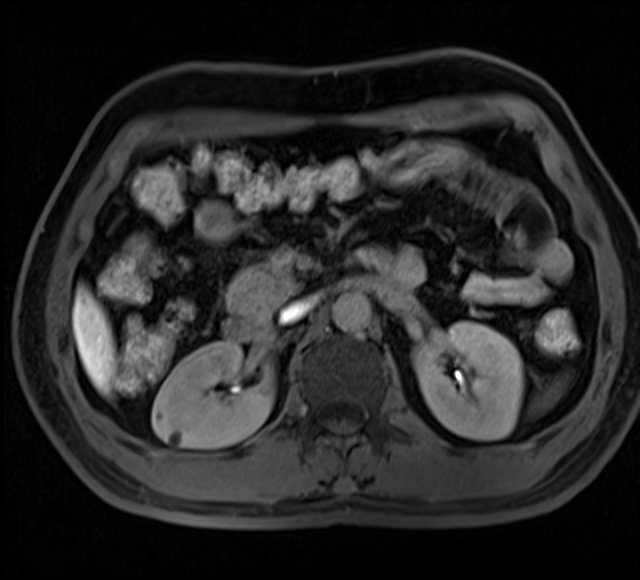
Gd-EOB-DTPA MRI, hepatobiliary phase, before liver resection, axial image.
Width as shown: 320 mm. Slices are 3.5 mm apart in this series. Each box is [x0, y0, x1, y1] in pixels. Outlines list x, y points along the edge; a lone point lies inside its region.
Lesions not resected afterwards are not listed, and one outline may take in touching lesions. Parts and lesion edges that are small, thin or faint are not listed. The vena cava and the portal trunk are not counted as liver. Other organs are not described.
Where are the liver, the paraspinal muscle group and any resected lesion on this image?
The liver lies at [74, 292, 111, 387]. The right paraspinal muscle group lies at [156, 440, 337, 503]. The left paraspinal muscle group is seen at [352, 444, 537, 501].
No resected lesion lies on this slice.